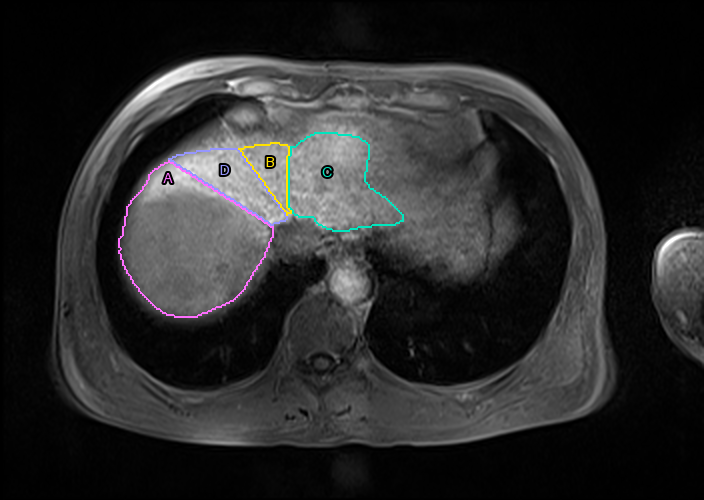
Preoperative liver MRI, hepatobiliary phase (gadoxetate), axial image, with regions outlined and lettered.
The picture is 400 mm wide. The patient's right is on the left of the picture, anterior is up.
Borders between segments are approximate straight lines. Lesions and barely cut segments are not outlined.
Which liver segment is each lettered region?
A: segment 7
B: segment 4
C: segment 2
D: segment 8